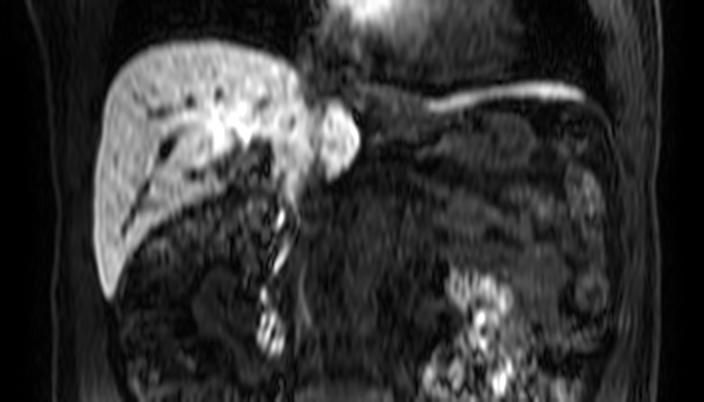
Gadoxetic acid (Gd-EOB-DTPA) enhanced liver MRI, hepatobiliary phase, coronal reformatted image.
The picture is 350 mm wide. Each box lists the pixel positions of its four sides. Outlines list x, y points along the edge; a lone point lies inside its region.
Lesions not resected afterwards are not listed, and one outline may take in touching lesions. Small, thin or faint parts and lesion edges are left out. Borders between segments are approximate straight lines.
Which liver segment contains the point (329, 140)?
Segment I.
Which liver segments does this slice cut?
Segments I, II, V and VIII.
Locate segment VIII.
left=104, top=40, right=303, bottom=132.
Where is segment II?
left=436, top=84, right=579, bottom=108.